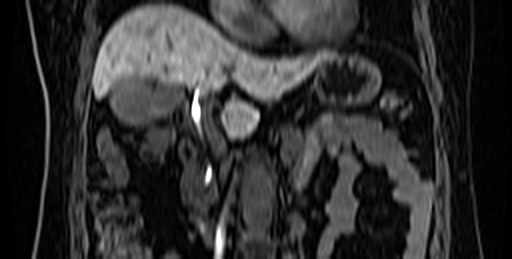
Preoperative liver MRI, hepatobiliary phase (gadoxetate), coronal reformatted image.
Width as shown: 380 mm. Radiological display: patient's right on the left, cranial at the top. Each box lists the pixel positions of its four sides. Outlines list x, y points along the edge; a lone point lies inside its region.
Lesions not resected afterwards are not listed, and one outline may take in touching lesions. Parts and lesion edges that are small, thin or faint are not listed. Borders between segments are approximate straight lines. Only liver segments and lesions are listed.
Segment I is seen at (239, 118). Segment II: (243, 67). Segment III lies at (264, 90). Segment IV: (186, 51). Segment VIII: (125, 55).
This slice passes through no resected lesion.